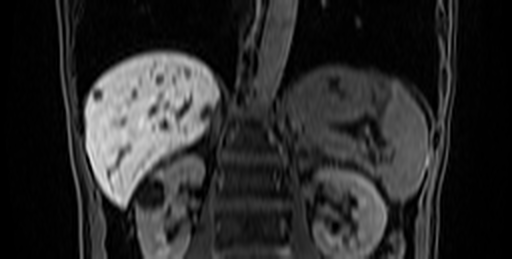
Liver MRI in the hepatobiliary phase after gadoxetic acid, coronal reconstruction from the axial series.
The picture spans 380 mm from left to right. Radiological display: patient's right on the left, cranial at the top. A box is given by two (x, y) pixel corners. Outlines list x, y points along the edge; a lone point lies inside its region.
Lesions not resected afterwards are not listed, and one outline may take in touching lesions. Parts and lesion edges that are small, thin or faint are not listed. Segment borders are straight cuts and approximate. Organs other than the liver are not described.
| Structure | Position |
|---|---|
| segment VI | (121, 145) |
| segment VII | (145, 82) |
This slice passes through no resected lesion.